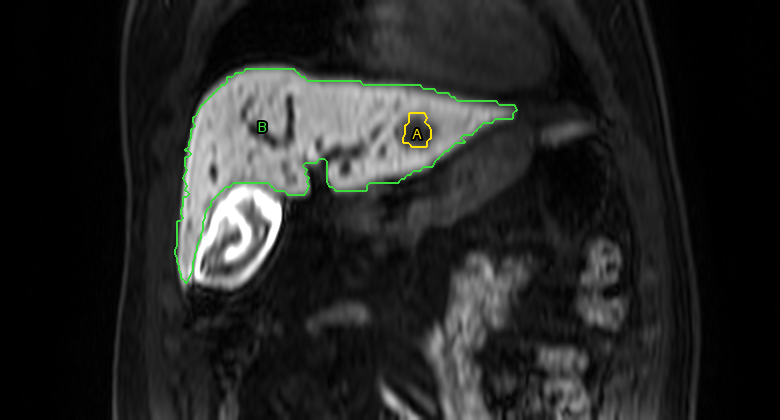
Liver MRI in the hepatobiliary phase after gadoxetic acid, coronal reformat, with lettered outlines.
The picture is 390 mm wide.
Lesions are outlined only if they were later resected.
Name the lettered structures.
A: hepatic lesion (later resected)
B: liver